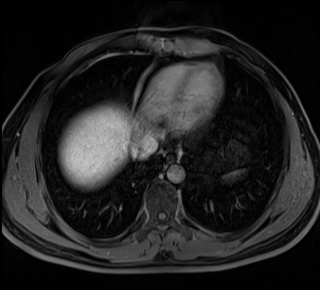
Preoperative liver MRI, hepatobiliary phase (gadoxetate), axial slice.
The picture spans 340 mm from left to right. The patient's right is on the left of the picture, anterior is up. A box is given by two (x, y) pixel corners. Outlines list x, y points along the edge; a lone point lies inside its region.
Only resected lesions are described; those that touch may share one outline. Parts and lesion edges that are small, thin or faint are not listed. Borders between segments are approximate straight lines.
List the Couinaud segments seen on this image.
S4, S7 and S8.
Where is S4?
Outline (103, 108) (111, 108) (122, 114) (125, 119) (126, 125) (128, 129) (127, 133) (97, 110).
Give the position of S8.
Outline (96, 111) (127, 134) (124, 154) (118, 157) (65, 165) (62, 158) (62, 149) (67, 133) (75, 121).
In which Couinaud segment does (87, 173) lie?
S7.
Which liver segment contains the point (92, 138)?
S8.